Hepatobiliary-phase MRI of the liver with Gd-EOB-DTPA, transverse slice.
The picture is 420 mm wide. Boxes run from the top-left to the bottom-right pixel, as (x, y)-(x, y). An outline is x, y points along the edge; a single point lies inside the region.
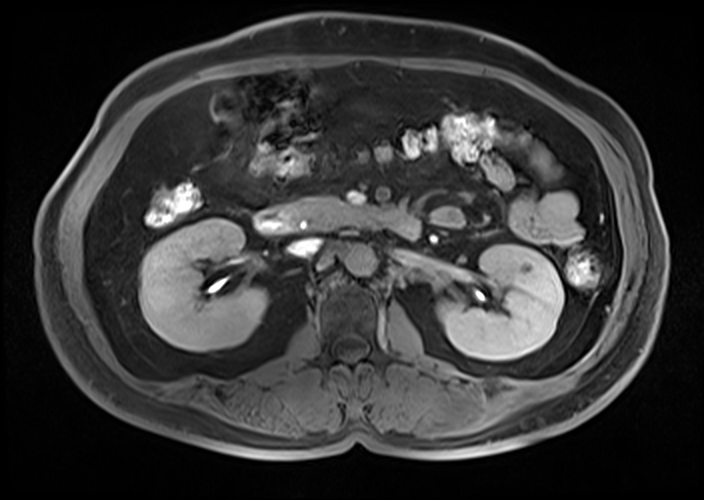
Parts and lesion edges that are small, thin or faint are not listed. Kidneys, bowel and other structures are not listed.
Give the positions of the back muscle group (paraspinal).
The right back muscle group (paraspinal) is seen at outline (312, 370) (321, 374) (324, 384) (332, 376) (337, 376) (347, 386) (345, 395) (337, 404) (339, 423) (333, 431) (316, 429) (299, 435) (272, 435) (244, 425) (226, 409) (232, 394) (242, 388) (253, 386) (267, 390) (284, 378). The left back muscle group (paraspinal) is seen at outline (392, 366) (403, 366) (442, 386) (473, 386) (486, 396) (493, 396) (495, 415) (469, 431) (449, 435) (416, 435) (413, 431) (378, 429) (372, 421) (372, 406) (364, 399) (360, 386) (368, 376) (383, 380).